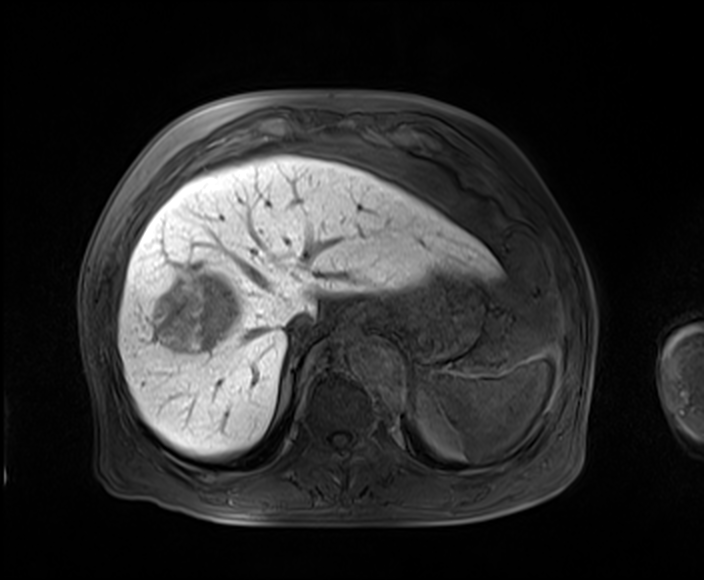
Liver MRI in the hepatobiliary phase after gadoxetic acid, axial slice.
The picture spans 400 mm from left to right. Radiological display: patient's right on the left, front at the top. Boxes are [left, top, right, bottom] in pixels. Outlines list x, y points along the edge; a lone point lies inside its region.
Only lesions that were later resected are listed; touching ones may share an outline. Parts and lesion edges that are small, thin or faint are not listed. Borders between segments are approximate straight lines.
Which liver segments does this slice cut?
Segments I, II, IV, VII and VIII.
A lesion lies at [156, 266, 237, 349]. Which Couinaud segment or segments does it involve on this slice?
Segment VIII.
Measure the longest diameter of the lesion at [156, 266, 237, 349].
About 50 mm.
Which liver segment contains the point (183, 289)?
Segment VIII.
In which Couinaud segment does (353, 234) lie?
Segment II.
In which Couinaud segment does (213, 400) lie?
Segment VII.